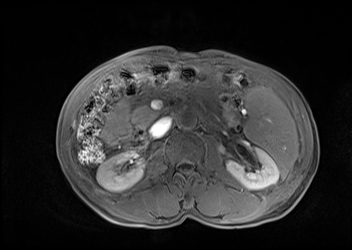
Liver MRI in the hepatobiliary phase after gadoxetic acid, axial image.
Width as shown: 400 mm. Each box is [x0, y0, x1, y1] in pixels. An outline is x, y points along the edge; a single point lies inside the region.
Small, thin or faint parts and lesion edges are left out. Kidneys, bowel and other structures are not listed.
{"spleen": "[244, 88, 297, 181]", "right paraspinal muscle group (erector spinae)": "[117, 184, 180, 219]", "left paraspinal muscle group (erector spinae)": "[191, 179, 256, 221]"}